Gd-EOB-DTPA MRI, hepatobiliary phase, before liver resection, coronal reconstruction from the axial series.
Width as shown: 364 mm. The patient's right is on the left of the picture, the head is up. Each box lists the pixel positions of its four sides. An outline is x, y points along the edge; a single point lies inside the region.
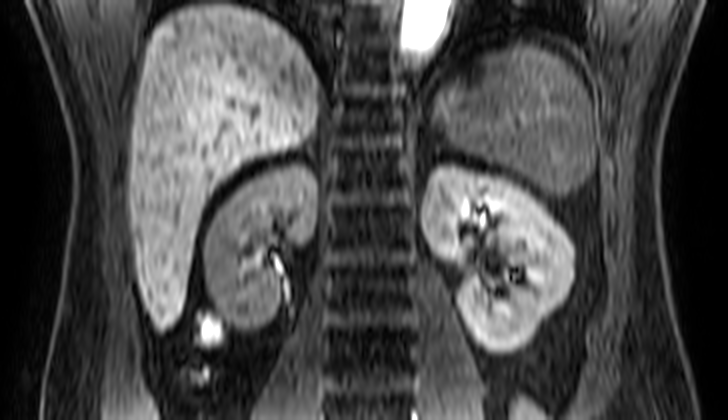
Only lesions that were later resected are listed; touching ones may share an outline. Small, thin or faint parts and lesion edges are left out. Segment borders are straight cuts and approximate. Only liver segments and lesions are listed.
Couinaud segment VI is seen at outline (134, 124) (313, 124) (292, 147) (245, 159) (209, 193) (195, 229) (181, 310) (168, 327) (159, 327) (154, 322) (138, 282) (130, 218). Couinaud segment VII: outline (204, 0) (250, 8) (295, 41) (317, 81) (314, 123) (134, 123) (146, 53) (156, 29) (173, 12) (189, 4) (202, 4).
No resected lesion lies on this slice.